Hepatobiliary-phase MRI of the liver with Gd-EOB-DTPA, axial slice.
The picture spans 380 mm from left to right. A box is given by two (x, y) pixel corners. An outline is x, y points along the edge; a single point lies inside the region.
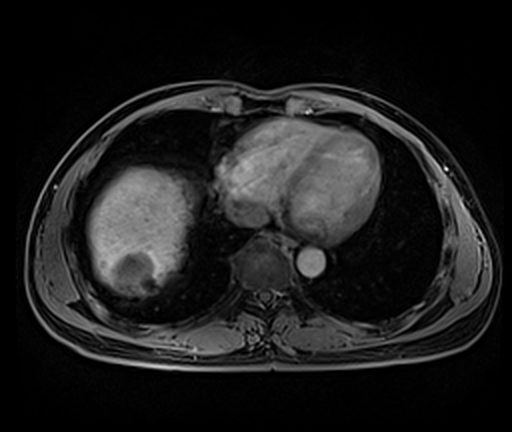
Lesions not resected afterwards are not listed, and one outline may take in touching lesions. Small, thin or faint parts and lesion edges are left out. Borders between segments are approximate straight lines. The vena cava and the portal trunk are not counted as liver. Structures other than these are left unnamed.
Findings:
- Liver: (88, 168)-(189, 295)
- Liver lesion 1: (98, 260)-(107, 267); in segment VIII; 7 mm across on this slice; hypointense to the surrounding liver
- Liver lesion 2: (112, 252)-(157, 295); lying in segment VII; longest diameter 36 mm here; hypointense relative to the liver